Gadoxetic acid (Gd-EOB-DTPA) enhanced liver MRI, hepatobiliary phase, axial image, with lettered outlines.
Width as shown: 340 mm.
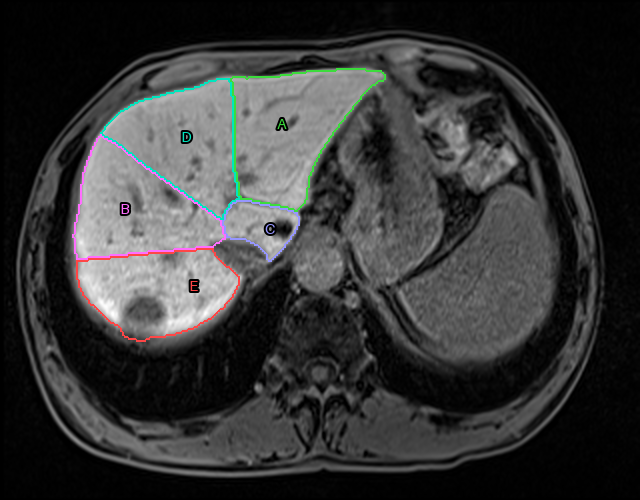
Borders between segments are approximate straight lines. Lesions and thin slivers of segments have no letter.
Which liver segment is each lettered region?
A: segment II
B: segment VIII
C: segment I
D: segment IV
E: segment VII